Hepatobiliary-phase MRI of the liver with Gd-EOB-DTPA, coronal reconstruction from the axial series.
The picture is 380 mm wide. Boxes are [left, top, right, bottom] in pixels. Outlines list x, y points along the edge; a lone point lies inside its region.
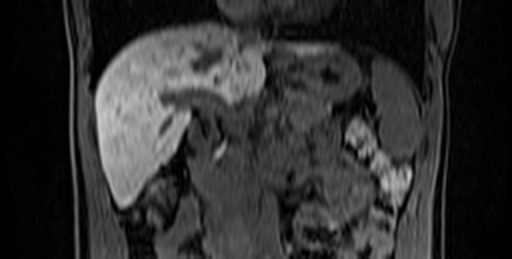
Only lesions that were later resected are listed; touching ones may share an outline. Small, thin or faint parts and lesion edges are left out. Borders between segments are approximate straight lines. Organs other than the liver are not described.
Segment I is seen at outline 244,45 253,45 257,49 263,61 265,79 256,96 249,96 246,100 227,100 216,91 214,85 228,61. Segment II occupies outline 290,45 329,45 331,51 320,52 318,56 297,56. Segment IV occupies outline 213,24 216,24 218,28 222,28 224,32 228,32 230,36 234,36 237,45 237,51 233,53 225,67 221,69 214,84 210,75 210,57 214,55 213,52 210,52. Segment V occupies outline 97,93 163,93 161,99 166,105 189,110 189,120 175,146 175,152 145,179 129,205 118,205 102,164 96,120. Segment VIII is seen at outline 173,24 211,25 209,75 213,88 185,88 182,92 98,92 98,86 110,61 131,40 137,40 145,32 155,32 157,28 171,28.